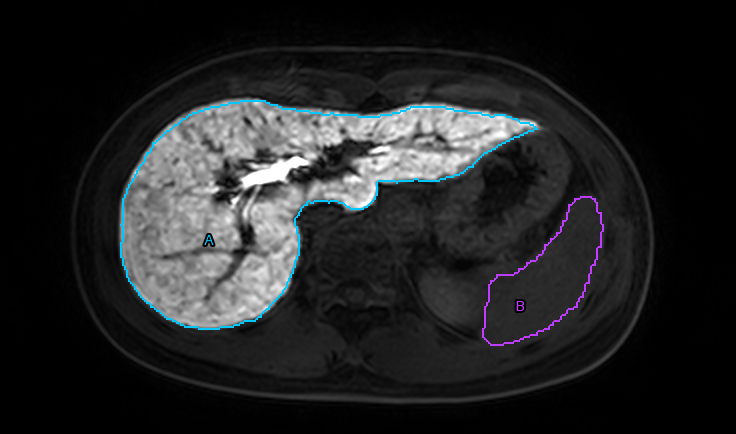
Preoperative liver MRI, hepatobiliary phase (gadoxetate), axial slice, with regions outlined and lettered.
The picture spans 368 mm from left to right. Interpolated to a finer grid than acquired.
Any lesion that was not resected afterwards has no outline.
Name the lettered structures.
A: liver
B: spleen